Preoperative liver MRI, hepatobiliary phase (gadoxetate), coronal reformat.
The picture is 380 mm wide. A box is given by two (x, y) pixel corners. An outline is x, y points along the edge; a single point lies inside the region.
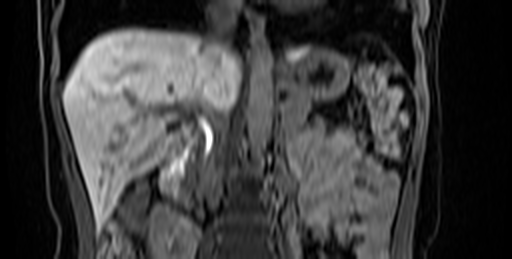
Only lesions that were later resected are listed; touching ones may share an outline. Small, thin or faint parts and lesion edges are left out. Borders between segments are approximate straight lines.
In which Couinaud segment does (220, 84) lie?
S1.
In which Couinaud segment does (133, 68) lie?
S8.
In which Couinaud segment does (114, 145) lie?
S5.
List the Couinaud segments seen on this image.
S1, S2, S5 and S8.